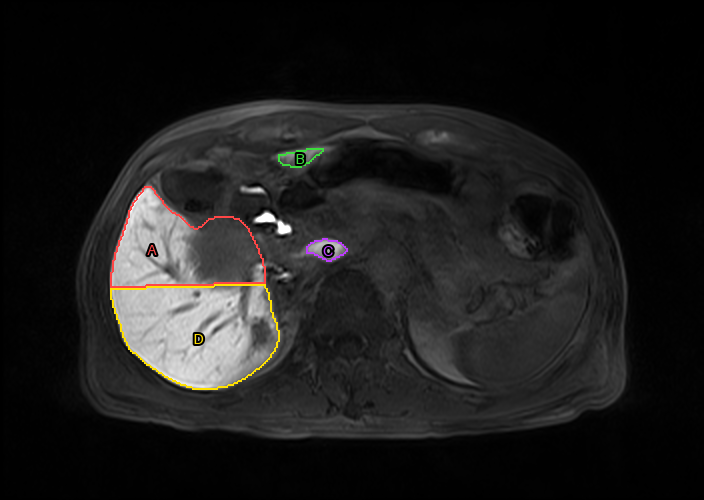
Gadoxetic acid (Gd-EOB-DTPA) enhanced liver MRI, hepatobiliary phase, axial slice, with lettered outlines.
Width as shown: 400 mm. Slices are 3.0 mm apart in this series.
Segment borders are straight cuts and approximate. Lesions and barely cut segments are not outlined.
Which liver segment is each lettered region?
A: S5
B: S3
C: S1
D: S6